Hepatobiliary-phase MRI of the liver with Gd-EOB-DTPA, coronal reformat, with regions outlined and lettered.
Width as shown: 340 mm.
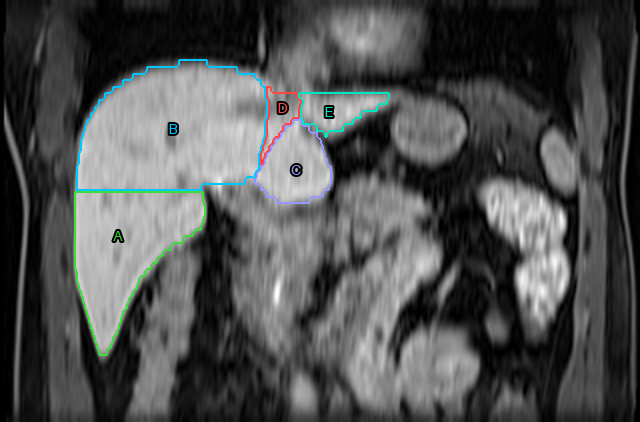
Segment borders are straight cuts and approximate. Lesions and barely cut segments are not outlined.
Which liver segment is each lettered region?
A: segment V (right anterior section, inferior)
B: segment VIII (right anterior section, superior)
C: segment I (caudate lobe)
D: segment IV (left medial section)
E: segment II (left lateral section, superior)